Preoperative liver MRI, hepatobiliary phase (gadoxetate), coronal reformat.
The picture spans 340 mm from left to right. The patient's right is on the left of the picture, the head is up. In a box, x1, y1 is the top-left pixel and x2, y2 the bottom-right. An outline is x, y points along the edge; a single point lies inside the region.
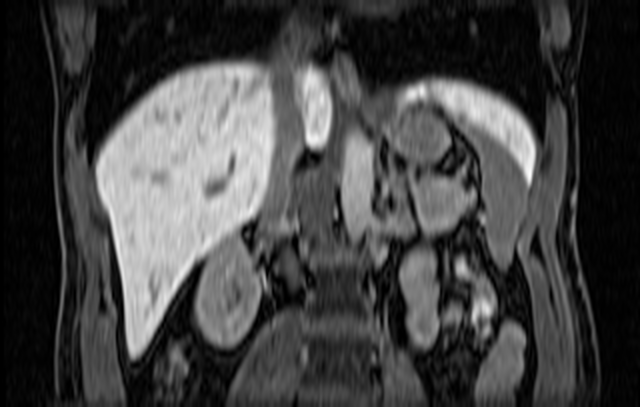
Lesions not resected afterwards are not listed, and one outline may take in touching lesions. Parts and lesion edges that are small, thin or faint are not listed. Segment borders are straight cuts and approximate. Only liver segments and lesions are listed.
Anatomy and findings:
- Segment I: outline 307,68 319,69 331,97 329,134 322,146 311,146 302,128 296,80
- Segment II: outline 439,79 448,79 451,85 480,85 482,90 492,90 523,117 471,118 468,112 457,112 444,101 406,100 407,90 413,90 415,85 436,85
- Segment III: outline 523,118 533,148 533,168 530,180 526,179 526,165 521,163 518,154 512,151 512,142 505,140 502,135 497,135 488,123 476,122 476,119
- Segment V: outline 99,164 269,164 269,168 265,190 245,219 227,219 224,225 175,225 172,231 113,231 106,204 100,196
- Segment VI: outline 227,220 238,220 239,224 225,231 191,261 151,337 143,349 133,355 126,337 124,289 114,232 172,232 175,226 224,226
- Segment VIII: outline 211,62 250,62 253,68 264,68 269,74 273,97 273,145 269,163 100,163 106,142 126,114 151,90 162,85 165,79 172,79 175,73 183,73 185,68 208,68
No resected lesion lies on this slice.